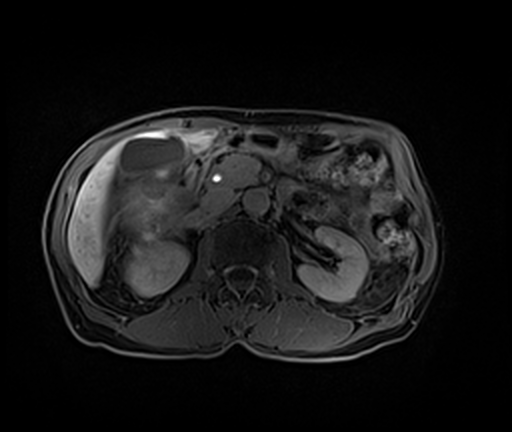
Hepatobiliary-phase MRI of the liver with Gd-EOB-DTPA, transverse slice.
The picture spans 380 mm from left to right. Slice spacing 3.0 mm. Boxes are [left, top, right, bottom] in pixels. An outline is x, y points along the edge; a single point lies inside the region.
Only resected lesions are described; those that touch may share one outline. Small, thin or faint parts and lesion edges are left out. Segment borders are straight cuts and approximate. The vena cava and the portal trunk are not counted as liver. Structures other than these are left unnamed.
The liver lies at outline 120,144 123,145 111,170 107,197 103,206 103,227 101,228 103,271 97,283 90,285 82,275 80,266 70,249 68,222 76,209 78,194 86,183 86,178 90,175 92,168 and outline 144,176 157,176 170,182 179,182 189,194 189,209 185,212 181,225 153,245 142,245 124,229 122,221 124,192 128,184 141,180. The right paraspinal musculature occupies outline 192,298 207,300 216,314 216,306 221,306 224,302 235,302 239,306 235,323 221,326 225,332 221,339 205,345 154,345 140,339 128,327 130,322 159,316 174,304. Left paraspinal musculature: outline 276,302 303,302 324,314 349,320 353,329 343,341 317,349 282,349 277,343 250,341 248,334 254,326 244,321 242,308 249,306 246,316 256,304 261,306 258,314 271,312. The liver lesion is seen at outline 140,184 179,186 189,194 189,209 153,245 140,243 122,219 122,198 132,186, located in S6 with extension into S5, longest diameter 53 mm here.